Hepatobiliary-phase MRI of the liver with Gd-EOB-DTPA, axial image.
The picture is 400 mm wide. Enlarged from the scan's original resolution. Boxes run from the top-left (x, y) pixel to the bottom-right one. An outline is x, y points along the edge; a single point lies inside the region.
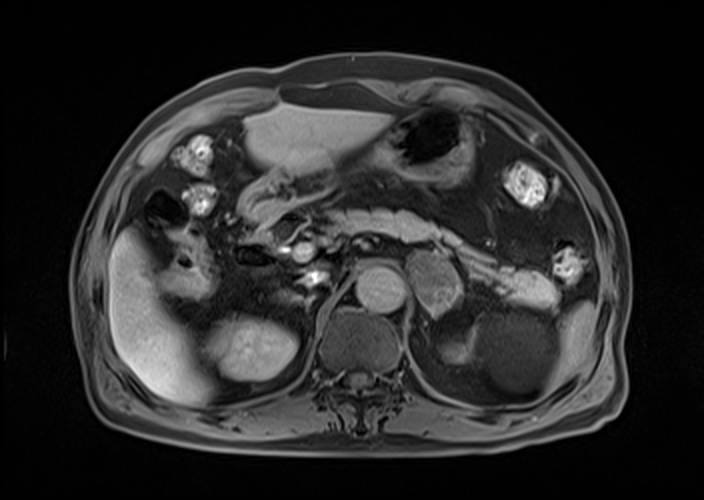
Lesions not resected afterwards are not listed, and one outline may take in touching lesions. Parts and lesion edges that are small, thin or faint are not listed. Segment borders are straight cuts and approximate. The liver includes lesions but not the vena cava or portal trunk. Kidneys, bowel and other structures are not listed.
The liver lies at outline 124,228 131,228 139,236 145,271 161,311 183,328 191,357 211,388 211,397 203,407 180,405 148,389 114,347 110,331 110,252 116,236 and outline 280,102 306,108 385,112 393,114 393,119 367,141 327,161 311,165 272,165 248,149 242,122 248,116 273,110. The spleen lies at outline 580,304 589,306 593,312 593,321 587,330 587,343 575,367 554,379 558,369 556,354 562,345 560,328 564,325 564,320 570,319 574,308.
No lesion that was later resected is cut by this slice.